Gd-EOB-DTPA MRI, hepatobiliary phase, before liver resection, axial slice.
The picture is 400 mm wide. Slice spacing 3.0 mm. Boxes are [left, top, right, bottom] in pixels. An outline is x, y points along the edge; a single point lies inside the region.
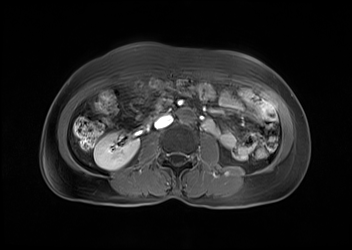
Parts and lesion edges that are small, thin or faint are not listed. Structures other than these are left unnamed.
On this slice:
- Right paraspinal musculature: [110, 166, 170, 194]
- Left paraspinal musculature: [181, 169, 243, 196]